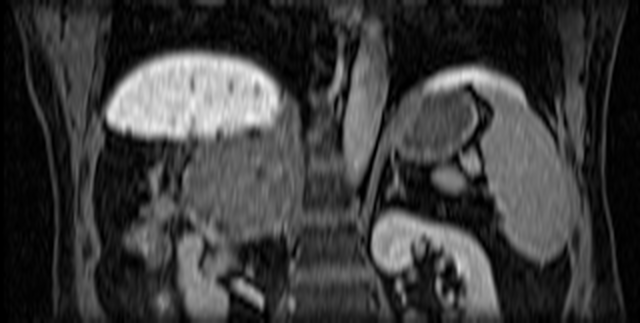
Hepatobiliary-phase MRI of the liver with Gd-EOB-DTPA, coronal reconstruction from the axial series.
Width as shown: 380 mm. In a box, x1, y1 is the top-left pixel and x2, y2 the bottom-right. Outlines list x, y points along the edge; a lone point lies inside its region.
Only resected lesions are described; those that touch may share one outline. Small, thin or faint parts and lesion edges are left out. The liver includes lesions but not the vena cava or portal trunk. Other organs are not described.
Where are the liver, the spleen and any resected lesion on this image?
The liver lies at box x1=108 y1=50 x2=299 y2=246 and outline 468,66 477,66 479,71 491,71 493,76 500,76 503,81 512,81 513,89 519,92 521,99 509,100 510,92 502,85 473,85 470,80 465,80 462,85 451,85 448,90 430,89 430,82 435,76 440,76 442,71 466,71. The spleen occupies x1=484 y1=91 x2=569 y2=256. The hepatic lesion is seen at x1=184 y1=121 x2=299 y2=246, 84 mm across on this slice, hypointense to the surrounding liver.